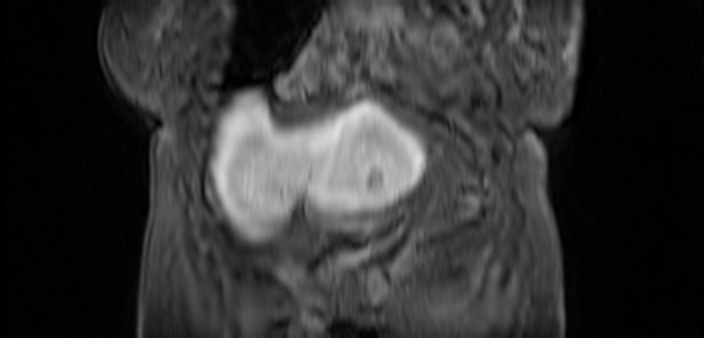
Preoperative liver MRI, hepatobiliary phase (gadoxetate), coronal reconstruction from the axial series.
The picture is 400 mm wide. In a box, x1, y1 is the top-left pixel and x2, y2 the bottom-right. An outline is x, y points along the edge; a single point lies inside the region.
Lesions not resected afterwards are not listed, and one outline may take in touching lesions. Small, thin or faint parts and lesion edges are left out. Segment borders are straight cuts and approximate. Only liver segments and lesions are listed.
S2 occupies outline 357,106 378,106 385,116 396,116 395,125 410,127 417,133 417,141 423,143 423,146 312,147 312,143 322,141 322,127 332,127 339,116 344,116 347,111 354,111. S3 lies at outline 312,148 417,148 421,154 421,167 409,188 399,189 388,205 379,205 376,210 355,210 352,216 333,216 330,210 310,204 306,186 310,178 308,154. S4 is seen at outline 241,95 254,95 261,106 305,127 321,127 321,141 312,142 307,154 305,194 289,207 283,225 264,237 230,220 216,172 224,122 232,120 230,112 242,104.
This slice passes through no resected lesion.